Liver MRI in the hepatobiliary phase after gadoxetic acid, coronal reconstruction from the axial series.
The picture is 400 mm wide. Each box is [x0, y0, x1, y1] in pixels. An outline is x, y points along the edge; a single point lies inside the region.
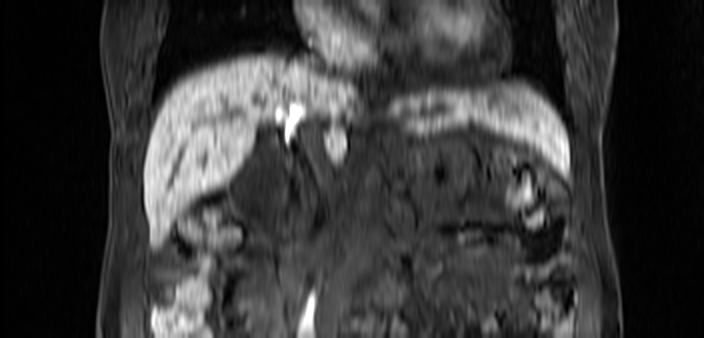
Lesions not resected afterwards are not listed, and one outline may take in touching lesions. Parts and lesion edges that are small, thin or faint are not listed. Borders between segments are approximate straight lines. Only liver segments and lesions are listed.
Segment 1: outline 329,111 337,112 345,133 345,141 347,146 340,163 332,162 332,159 328,157 324,146 324,133 328,130 330,125 330,117 328,115. Segment 2 is seen at outline 337,79 342,79 345,85 351,85 353,91 353,98 349,101 347,114 340,116 336,110 332,110 and outline 507,79 528,79 557,112 559,120 392,120 396,114 396,101 404,100 407,95 418,95 421,90 494,90 496,85 504,85. Segment 3 occupies outline 409,121 560,121 569,143 567,178 554,163 548,162 546,154 533,142 519,142 516,136 497,136 488,126 443,126 440,131 425,131 422,136 413,136. Segment 4 is seen at outline 306,69 311,74 322,74 325,79 335,80 333,104 327,115 321,115 318,110 306,110. Segment 5 lies at outline 157,121 268,121 273,130 266,136 253,138 253,146 230,179 213,184 210,189 201,189 199,194 193,194 181,205 169,223 161,246 151,247 144,199 144,165. Segment 8 lies at outline 241,53 274,53 285,63 298,63 305,69 305,110 281,110 270,121 158,120 174,85 187,74 198,74 201,69 208,69 211,63 238,58.
No lesion that was later resected is cut by this slice.